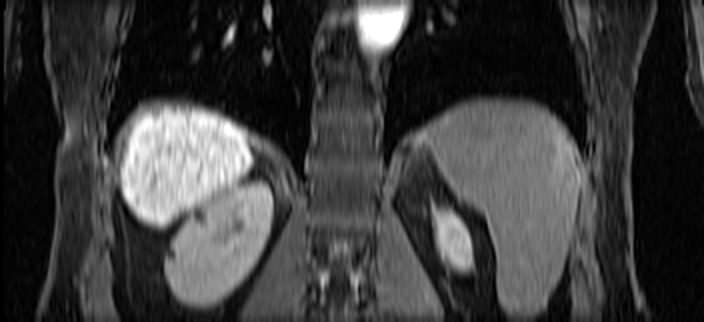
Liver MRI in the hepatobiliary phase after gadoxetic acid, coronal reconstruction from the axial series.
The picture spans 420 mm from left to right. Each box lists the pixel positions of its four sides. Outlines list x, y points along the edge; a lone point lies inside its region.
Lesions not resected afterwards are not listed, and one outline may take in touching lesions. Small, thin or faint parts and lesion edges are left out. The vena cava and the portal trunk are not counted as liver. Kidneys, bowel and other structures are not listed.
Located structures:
- Liver: outline (148, 106) (205, 106) (215, 116) (228, 116) (247, 132) (247, 144) (253, 157) (247, 174) (236, 185) (219, 185) (218, 195) (201, 200) (192, 210) (181, 210) (163, 230) (152, 230) (150, 225) (138, 220) (122, 194) (124, 182) (120, 172) (128, 142) (136, 129) (136, 117) (142, 116)
- Spleen: outline (466, 101) (527, 101) (557, 122) (565, 142) (573, 172) (565, 245) (551, 273) (549, 300) (541, 301) (541, 310) (525, 321) (509, 316) (500, 300) (498, 247) (488, 217) (446, 184) (428, 144) (434, 122)
No resected lesion lies on this slice.